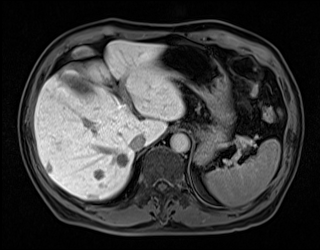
Liver MRI in the hepatobiliary phase after gadoxetic acid, transverse slice.
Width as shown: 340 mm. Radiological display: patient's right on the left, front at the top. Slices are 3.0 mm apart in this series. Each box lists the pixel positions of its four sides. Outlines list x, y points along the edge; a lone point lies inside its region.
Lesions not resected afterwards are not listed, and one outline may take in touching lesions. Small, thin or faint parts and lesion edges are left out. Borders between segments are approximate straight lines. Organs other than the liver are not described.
Couinaud segment I lies at outline (146, 118) (155, 121) (160, 121) (167, 123) (167, 126) (164, 132) (159, 137) (158, 137) (156, 140) (147, 146) (144, 145) (146, 142) (146, 139) (143, 135) (137, 135) (135, 137) (133, 137) (129, 125) (134, 119) (141, 120). Couinaud segment III: outline (114, 40) (166, 45) (167, 48) (162, 60) (162, 69) (166, 77) (175, 85) (181, 96) (184, 106) (184, 114) (181, 117) (173, 121) (155, 120) (144, 116) (135, 108) (132, 97) (124, 82) (113, 76) (105, 59) (106, 46). Couinaud segment IV is seen at outline (92, 60) (100, 60) (104, 65) (107, 65) (112, 79) (103, 82) (120, 101) (129, 108) (136, 118) (129, 122) (85, 95) (92, 92) (94, 88) (93, 81) (87, 73) (87, 65). Couinaud segment VII occupies outline (68, 136) (132, 136) (133, 139) (129, 144) (129, 147) (133, 150) (130, 169) (123, 186) (115, 194) (104, 199) (95, 200) (79, 198) (53, 180) (39, 154) (37, 137). Couinaud segment VIII: outline (51, 76) (55, 76) (128, 122) (131, 135) (36, 136) (34, 132) (35, 102) (44, 83). Hepatic lesion 1 lies at outline (48, 161) (50, 163) (51, 163) (50, 164) (50, 165) (52, 167) (52, 171) (51, 172) (48, 172) (46, 169) (46, 168) (47, 167) (47, 162), lying in Couinaud segment VII, measuring 13 mm on this slice. Hepatic lesion 2 is seen at outline (89, 193) (91, 193) (92, 194) (97, 194) (100, 199) (96, 199) (95, 200) (93, 200) (92, 199) (91, 200) (90, 200) (87, 197), located in Couinaud segment VII, 15 mm across on this slice, hypointense to the surrounding liver. Hepatic lesion 3: outline (96, 169) (102, 169) (104, 171) (104, 177) (102, 179) (97, 180) (93, 176) (93, 173), in Couinaud segment VII, 14 mm across on this slice, hypointense to the surrounding liver. Hepatic lesion 4: outline (122, 152) (125, 153) (128, 158) (128, 162) (124, 166) (124, 167) (123, 166) (120, 167) (117, 165) (117, 162) (116, 161) (116, 156), located in Couinaud segment VII, measuring 17 mm on this slice, darker than the surrounding parenchyma.